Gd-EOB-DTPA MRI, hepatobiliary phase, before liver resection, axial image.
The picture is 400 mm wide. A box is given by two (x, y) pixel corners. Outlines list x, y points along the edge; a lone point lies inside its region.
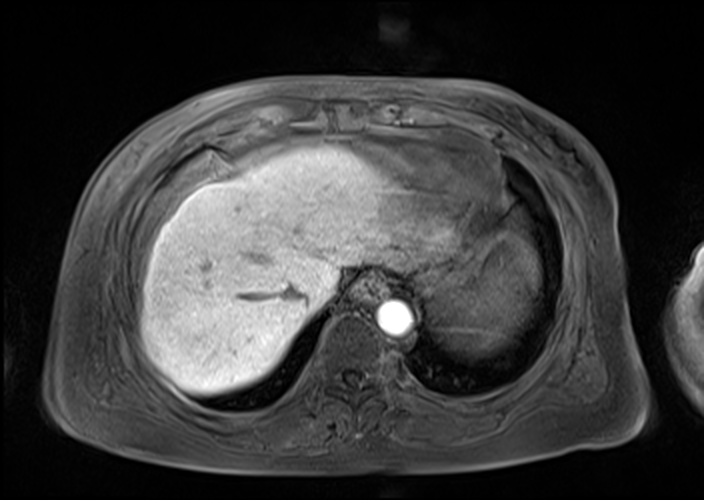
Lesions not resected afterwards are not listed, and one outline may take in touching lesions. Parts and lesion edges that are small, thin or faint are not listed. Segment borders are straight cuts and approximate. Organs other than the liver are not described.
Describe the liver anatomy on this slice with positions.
Segment I lies at (319, 282). Segment II lies at (351, 213). Segment IV lies at (261, 213). Segment VII lies at (204, 347). Segment VIII lies at (189, 263).
No lesion that was later resected is cut by this slice.